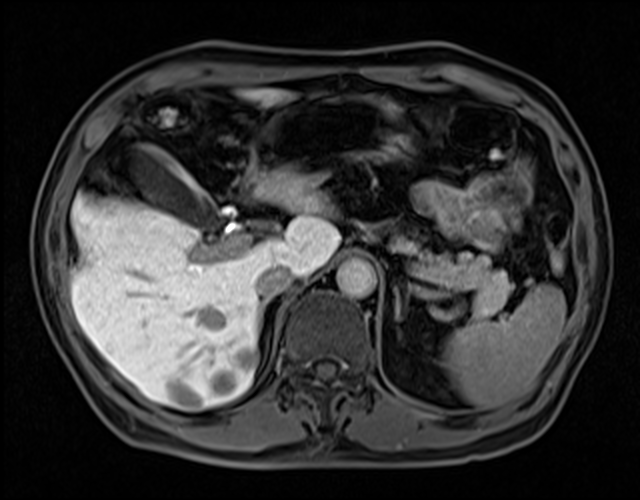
Gd-EOB-DTPA MRI, hepatobiliary phase, before liver resection, axial image.
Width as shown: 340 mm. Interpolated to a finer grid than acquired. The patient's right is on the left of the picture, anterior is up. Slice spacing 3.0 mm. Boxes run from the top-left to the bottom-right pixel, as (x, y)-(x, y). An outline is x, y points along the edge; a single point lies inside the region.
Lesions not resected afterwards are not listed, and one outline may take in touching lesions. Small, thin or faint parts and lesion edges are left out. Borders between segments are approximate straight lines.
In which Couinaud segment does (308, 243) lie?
Segment 1.
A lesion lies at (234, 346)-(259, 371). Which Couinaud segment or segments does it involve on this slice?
Segment 6.
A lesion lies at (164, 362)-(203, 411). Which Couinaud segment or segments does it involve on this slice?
Segment 6.
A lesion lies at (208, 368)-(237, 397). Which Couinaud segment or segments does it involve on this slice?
Segment 6.
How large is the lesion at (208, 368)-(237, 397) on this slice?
About 18 mm.
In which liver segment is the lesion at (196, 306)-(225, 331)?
Segment 6.
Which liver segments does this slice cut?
Segments 1, 3, 5 and 6.
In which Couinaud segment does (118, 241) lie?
Segment 5.
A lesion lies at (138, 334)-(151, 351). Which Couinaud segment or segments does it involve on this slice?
Segment 6.
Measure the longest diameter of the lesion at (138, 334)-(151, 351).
About 10 mm.